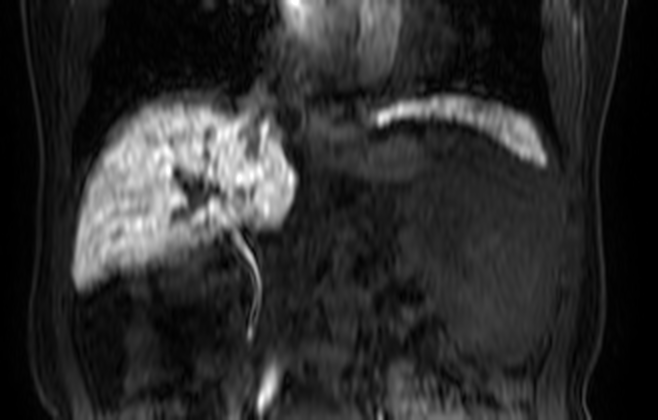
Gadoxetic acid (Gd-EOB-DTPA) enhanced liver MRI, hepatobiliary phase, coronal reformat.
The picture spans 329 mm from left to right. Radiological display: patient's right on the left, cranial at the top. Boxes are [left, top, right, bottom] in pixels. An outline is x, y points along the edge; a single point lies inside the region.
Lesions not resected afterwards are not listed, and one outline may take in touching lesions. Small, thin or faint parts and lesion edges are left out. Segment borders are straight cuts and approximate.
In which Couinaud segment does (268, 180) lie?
Segment I.
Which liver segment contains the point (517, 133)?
Segment II.
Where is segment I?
Outline 260,132 281,133 281,146 295,169 293,174 299,177 295,181 295,202 280,227 255,227 258,217 248,210 250,205 236,203 248,197 234,195 238,189 226,186 226,181 252,158.
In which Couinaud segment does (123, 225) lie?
Segment V.
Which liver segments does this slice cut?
Segments I, II, V and VIII.
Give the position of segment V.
Outline 87,184 172,184 187,197 189,212 248,204 257,218 213,227 210,243 193,243 192,251 171,255 172,263 117,267 94,291 77,291 72,261.